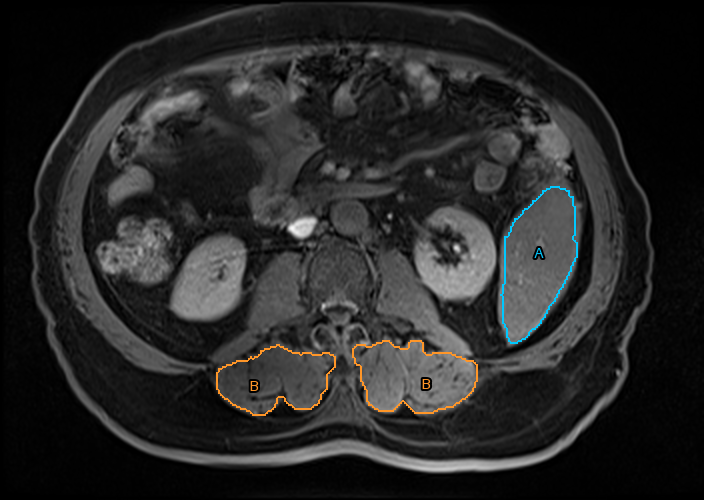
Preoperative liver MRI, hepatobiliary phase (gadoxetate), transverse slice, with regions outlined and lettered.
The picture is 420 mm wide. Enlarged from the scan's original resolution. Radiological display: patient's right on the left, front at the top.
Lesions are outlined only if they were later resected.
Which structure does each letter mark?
A: spleen
B: paraspinal muscle group